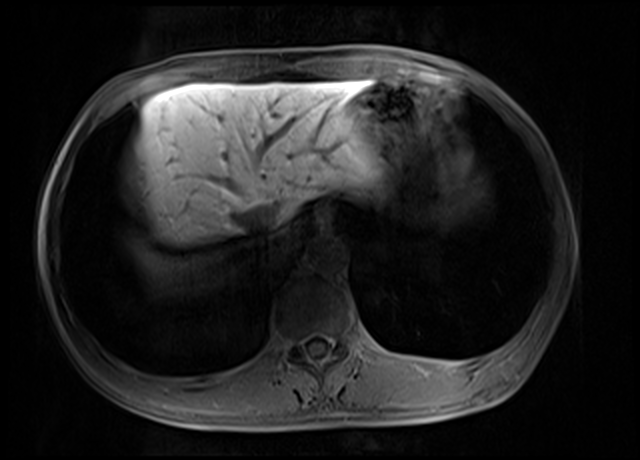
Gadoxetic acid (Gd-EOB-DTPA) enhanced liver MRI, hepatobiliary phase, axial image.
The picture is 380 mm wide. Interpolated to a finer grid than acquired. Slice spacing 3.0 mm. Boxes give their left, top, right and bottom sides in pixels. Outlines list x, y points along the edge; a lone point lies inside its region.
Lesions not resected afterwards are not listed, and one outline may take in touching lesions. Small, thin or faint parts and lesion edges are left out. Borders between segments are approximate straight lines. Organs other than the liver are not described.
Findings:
- Segment I: left=278, top=200, right=301, bottom=221
- Segment II: left=248, top=80, right=381, bottom=203
- Segment IV: outline (190, 84) (247, 84) (263, 203) (252, 203) (237, 187) (202, 163) (178, 139) (152, 103) (154, 96)
- Segment VII: left=156, top=218, right=231, bottom=243
- Segment VIII: outline (150, 100) (177, 139) (202, 164) (255, 205) (231, 217) (154, 221) (140, 191) (136, 165) (136, 140) (142, 129) (142, 110)